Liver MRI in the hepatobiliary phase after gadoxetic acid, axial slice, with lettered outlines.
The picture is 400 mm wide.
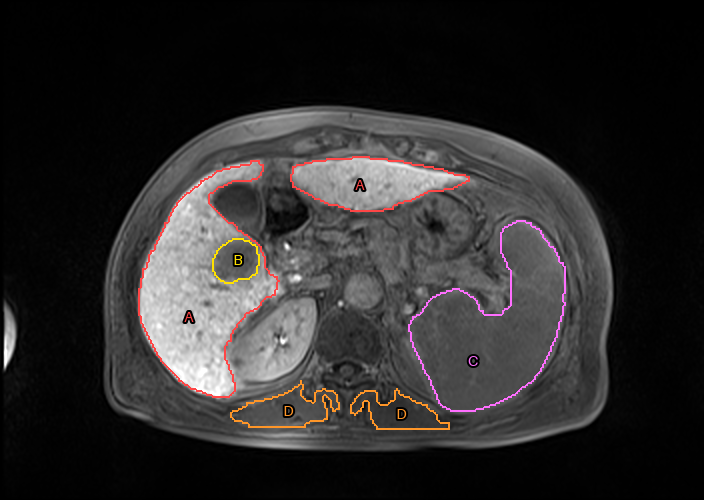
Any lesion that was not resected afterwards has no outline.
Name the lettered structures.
A: liver
B: focal liver lesion (later resected)
C: spleen
D: back muscle group (paraspinal)